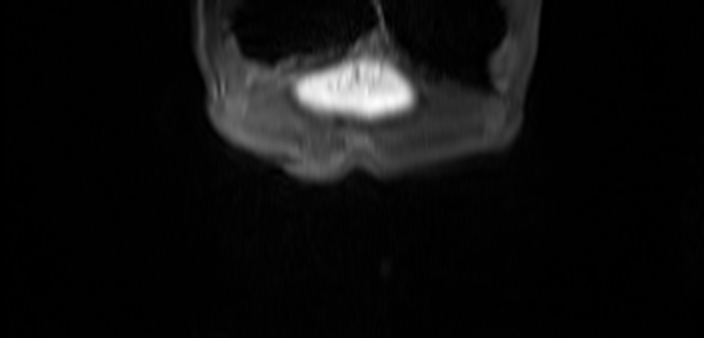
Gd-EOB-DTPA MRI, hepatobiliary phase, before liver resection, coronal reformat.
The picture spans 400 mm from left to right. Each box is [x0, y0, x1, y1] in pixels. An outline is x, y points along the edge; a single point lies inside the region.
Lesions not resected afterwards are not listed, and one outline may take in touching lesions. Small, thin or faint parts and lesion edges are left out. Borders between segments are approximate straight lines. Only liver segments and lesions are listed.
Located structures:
- S2: outline 360,53 384,53 390,58 393,67 417,85 415,99 340,99 342,91 356,83 362,61
- S3: outline 335,100 415,100 415,104 412,110 405,110 402,115 377,115 375,120 346,120 344,115 339,115 334,110
- S4: outline 355,53 359,53 361,59 355,83 341,91 328,115 322,110 305,110 298,104 292,93 295,79 306,79 315,69 332,69 335,63 354,63
No resected lesion lies on this slice.